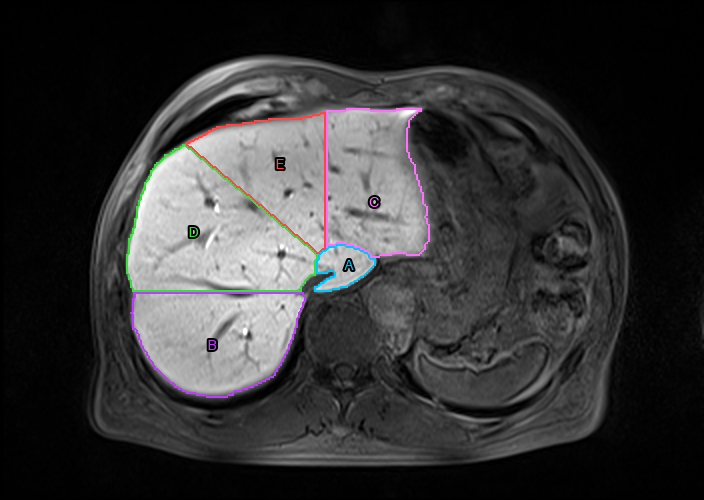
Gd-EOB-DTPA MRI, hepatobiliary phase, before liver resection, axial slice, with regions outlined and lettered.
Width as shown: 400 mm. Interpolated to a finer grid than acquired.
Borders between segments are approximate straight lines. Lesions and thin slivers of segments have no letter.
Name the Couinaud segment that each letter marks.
A: Couinaud segment I
B: Couinaud segment VII
C: Couinaud segment II
D: Couinaud segment VIII
E: Couinaud segment IV